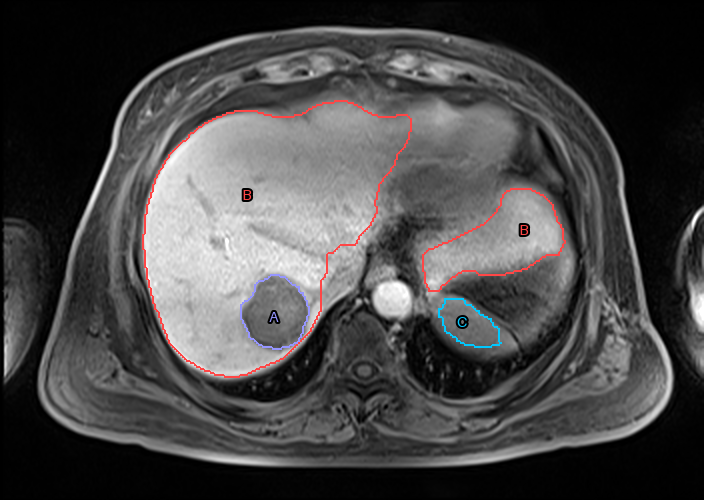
Hepatobiliary-phase MRI of the liver with Gd-EOB-DTPA, axial image, with regions outlined and lettered.
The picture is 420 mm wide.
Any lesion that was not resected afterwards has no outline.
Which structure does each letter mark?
A: lesion (later resected)
B: liver
C: spleen